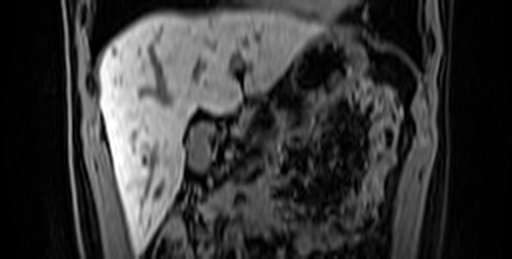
Preoperative liver MRI, hepatobiliary phase (gadoxetate), coronal reformat.
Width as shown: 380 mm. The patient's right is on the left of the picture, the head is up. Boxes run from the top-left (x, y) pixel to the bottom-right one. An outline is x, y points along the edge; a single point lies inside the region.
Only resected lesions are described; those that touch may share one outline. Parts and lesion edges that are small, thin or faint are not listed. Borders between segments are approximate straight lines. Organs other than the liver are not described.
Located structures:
- Segment II: (238, 8) to (327, 60)
- Segment III: (244, 61) to (289, 92)
- Segment IV: (198, 8) to (241, 112)
- Segment V: (102, 109) to (193, 254)
- Segment VIII: (100, 12) to (201, 109)